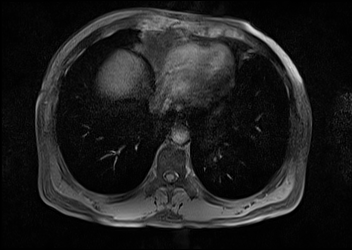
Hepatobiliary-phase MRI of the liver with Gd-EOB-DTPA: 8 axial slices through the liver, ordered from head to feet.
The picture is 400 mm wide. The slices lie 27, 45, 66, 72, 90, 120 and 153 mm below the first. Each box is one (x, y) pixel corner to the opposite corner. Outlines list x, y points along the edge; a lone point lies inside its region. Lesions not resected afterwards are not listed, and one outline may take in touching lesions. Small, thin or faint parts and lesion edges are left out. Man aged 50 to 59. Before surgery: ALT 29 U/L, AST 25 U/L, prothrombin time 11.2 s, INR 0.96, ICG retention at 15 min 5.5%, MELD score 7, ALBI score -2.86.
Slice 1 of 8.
Cuts the liver.
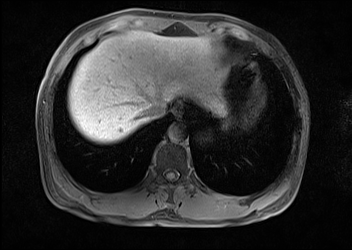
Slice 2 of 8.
Cuts the liver.
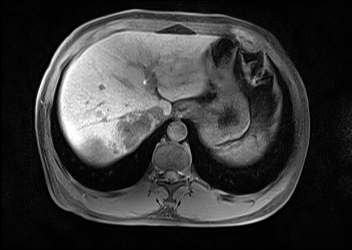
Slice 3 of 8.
Cuts the liver. Hepatic lesion at outline 141,114 152,116 154,126 142,138 138,146 127,152 111,154 101,164 92,163 81,155 80,147 88,139 98,137 105,145 115,138 116,124 119,120, longest diameter 93 mm here, darker than the surrounding parenchyma.
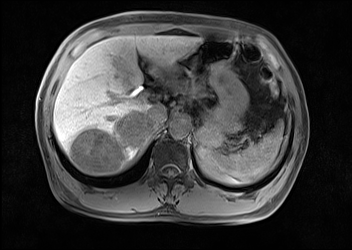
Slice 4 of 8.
Cuts the liver. Hepatic lesion at (70, 111) to (156, 173), measuring 105 mm on this slice, darker than the surrounding parenchyma.
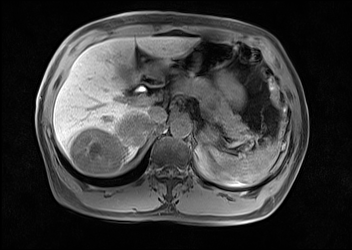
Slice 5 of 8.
Cuts the liver. Hepatic lesion at (69, 111) to (151, 175), longest diameter 102 mm here, hypointense to the surrounding liver.
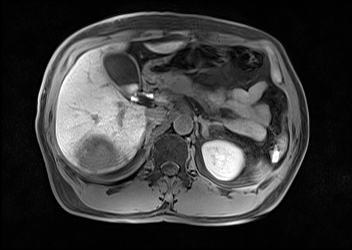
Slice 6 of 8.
Cuts the liver. Hepatic lesion at (74, 134) to (119, 170), longest diameter 53 mm here, hypointense relative to the liver.
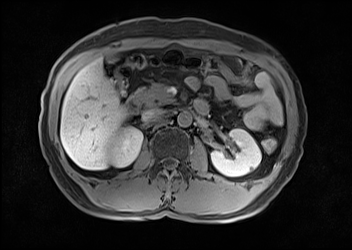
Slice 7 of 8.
Cuts the liver.
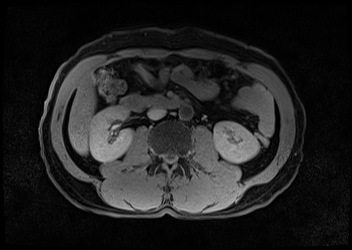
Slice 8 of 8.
Cuts the liver.
Overall: hepatic lesion, up to 107 mm across; later resected. Pathology result on record: hepatocellular carcinoma.
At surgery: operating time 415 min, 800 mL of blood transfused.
No post-hepatectomy liver failure of grade B or C was recorded.